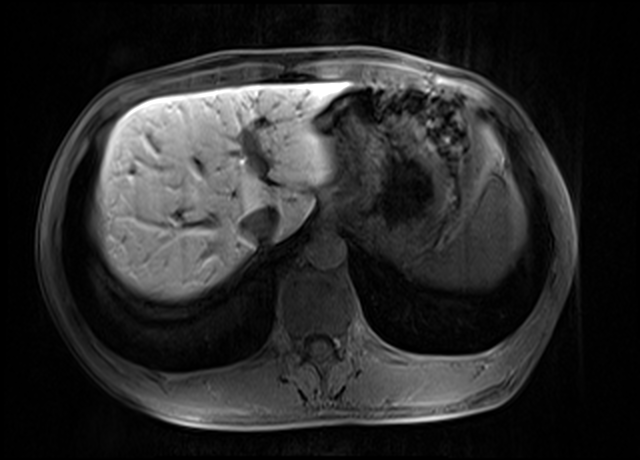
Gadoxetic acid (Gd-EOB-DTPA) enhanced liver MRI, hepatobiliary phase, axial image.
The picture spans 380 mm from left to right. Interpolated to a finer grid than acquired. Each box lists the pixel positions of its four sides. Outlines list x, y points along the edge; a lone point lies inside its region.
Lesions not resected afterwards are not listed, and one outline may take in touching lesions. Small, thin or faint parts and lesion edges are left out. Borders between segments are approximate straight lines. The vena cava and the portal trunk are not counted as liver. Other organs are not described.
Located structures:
- Liver: left=96, top=82, right=343, bottom=297
- Spleen: outline (492, 178) (499, 178) (507, 190) (513, 238) (509, 259) (489, 279) (440, 281) (430, 277) (426, 264) (435, 262) (438, 256) (449, 252) (460, 241) (466, 226) (478, 215) (482, 196)
This slice passes through no resected lesion.